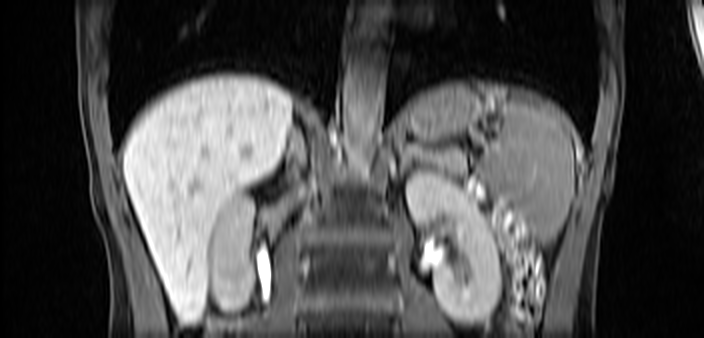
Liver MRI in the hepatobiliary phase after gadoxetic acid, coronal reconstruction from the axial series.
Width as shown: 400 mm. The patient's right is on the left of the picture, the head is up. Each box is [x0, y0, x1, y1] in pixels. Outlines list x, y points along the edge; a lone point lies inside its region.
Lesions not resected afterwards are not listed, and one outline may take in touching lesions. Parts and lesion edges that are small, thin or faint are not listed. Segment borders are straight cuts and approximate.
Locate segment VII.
Outline 201,74 246,74 249,79 264,79 275,90 284,90 293,101 285,142 178,142 178,133 170,130 166,120 160,120 156,106 159,100 170,98 176,85 186,85.
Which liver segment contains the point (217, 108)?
Segment VII.
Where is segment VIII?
Outline 156,101 155,114 160,121 167,122 171,132 177,133 177,142 126,142 126,138 134,130 138,117 146,116 149,111 152,111.
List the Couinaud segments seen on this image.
Segments V, VI, VII and VIII.